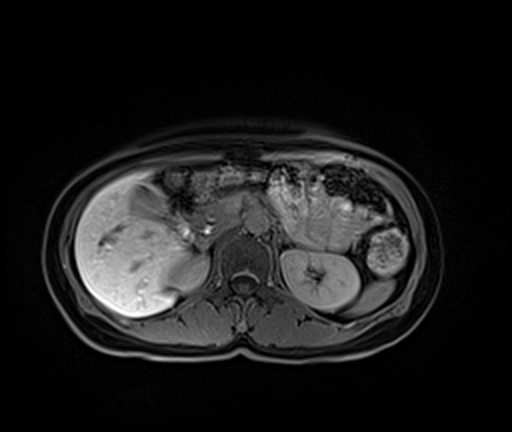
Liver MRI in the hepatobiliary phase after gadoxetic acid, transverse slice.
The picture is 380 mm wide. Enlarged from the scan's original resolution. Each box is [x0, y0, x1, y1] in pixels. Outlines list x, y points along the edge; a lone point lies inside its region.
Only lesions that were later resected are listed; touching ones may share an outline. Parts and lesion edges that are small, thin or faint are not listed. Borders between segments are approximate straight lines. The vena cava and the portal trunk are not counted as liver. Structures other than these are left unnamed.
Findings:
- Liver: outline 132,176 139,177 131,184 129,190 131,209 138,216 161,224 165,231 173,236 181,250 181,257 167,272 161,288 161,291 171,298 171,305 149,315 124,315 100,301 86,287 76,261 76,232 88,204 106,186
- Spleen: outline 374,282 393,282 393,291 391,292 391,295 381,305 378,305 369,311 364,311 363,313 344,313 362,299 362,296 366,293 366,290
- Right paraspinal musculature: outline 196,304 209,304 214,310 227,308 232,304 237,306 239,315 231,326 227,341 205,345 170,341 154,337 146,333 142,327 146,320 179,318 182,312
- Left paraspinal musculature: outline 274,306 287,308 294,314 303,316 306,322 313,320 335,326 337,335 327,341 296,343 293,347 262,345 250,335 252,326 248,321 248,310 259,308 269,316
This slice passes through no resected lesion.